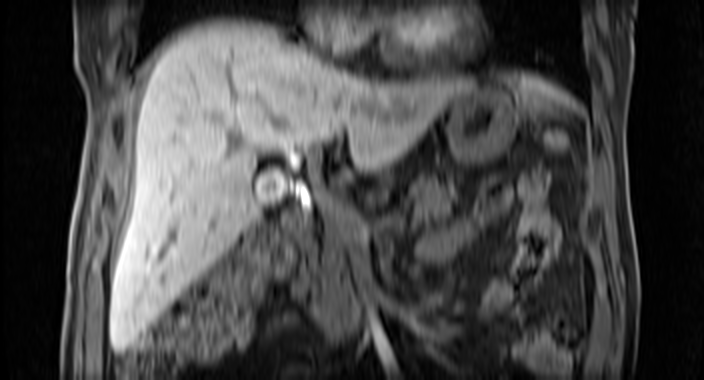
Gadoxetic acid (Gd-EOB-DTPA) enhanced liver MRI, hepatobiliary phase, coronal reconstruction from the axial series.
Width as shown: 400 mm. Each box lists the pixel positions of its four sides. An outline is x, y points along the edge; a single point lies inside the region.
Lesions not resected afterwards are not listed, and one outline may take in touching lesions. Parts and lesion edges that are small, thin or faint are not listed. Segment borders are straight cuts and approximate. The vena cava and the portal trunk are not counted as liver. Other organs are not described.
Liver: outline (199, 21) (258, 21) (287, 48) (308, 53) (349, 79) (370, 84) (472, 79) (473, 88) (442, 105) (421, 135) (384, 168) (366, 173) (355, 168) (346, 131) (292, 152) (255, 152) (251, 193) (259, 207) (257, 220) (239, 231) (231, 246) (138, 337) (115, 347) (110, 302) (136, 199) (136, 133) (144, 96) (168, 43).
No lesion that was later resected is cut by this slice.